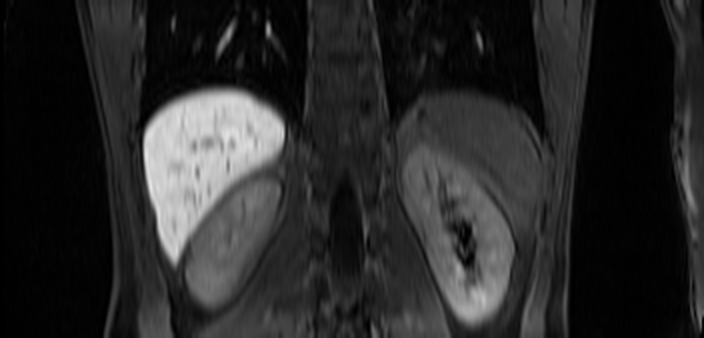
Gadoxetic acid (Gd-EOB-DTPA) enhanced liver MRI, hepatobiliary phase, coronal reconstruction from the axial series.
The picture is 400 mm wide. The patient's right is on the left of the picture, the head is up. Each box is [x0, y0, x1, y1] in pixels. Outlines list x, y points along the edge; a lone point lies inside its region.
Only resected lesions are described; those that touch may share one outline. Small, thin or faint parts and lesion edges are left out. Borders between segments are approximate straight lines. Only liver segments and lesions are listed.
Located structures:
- Segment 6: outline 146,180 237,180 201,217 179,254 176,268 164,257 158,241 156,217
- Segment 7: outline 206,85 242,90 245,95 256,95 275,111 280,111 285,138 281,151 272,163 261,163 250,173 241,173 238,179 145,179 142,133 150,117 173,95 184,95 187,90 204,90
No resected lesion lies on this slice.